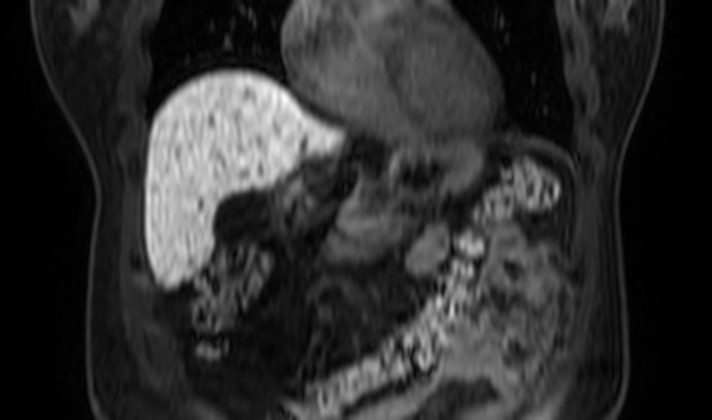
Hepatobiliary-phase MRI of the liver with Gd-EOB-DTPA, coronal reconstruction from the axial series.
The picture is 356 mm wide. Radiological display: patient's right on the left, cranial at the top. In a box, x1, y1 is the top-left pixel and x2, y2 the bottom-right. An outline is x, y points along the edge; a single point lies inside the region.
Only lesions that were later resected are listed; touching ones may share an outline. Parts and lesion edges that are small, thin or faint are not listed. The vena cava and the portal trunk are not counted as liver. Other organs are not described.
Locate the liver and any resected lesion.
The liver is seen at outline 217,72 248,72 270,80 307,116 334,128 341,138 330,151 303,155 268,187 249,187 225,195 215,209 213,246 207,258 190,275 167,287 154,274 146,242 150,137 160,109 175,92 193,80.
No lesion that was later resected is cut by this slice.